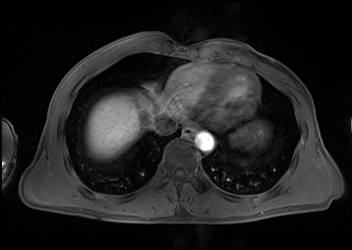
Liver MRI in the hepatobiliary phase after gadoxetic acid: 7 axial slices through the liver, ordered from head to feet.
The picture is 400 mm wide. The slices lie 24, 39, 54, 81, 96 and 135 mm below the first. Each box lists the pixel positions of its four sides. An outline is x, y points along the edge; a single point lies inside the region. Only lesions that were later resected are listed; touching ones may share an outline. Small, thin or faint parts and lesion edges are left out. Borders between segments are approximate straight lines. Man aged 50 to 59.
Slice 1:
Cuts S4, S7 and S8.
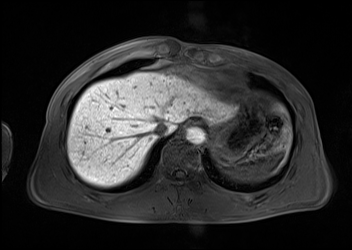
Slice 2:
Cuts S1, S2, S4, S7 and S8.
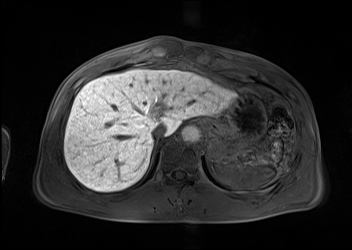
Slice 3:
Cuts S1, S2, S4, S7 and S8.
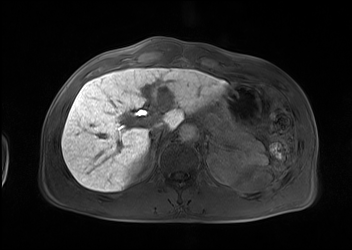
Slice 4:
Cuts S1, S3, S4, S7 and S8. Focal liver lesion at left=156, top=85, right=175, bottom=111, in S3, measuring 32 mm on this slice, darker than the surrounding parenchyma.
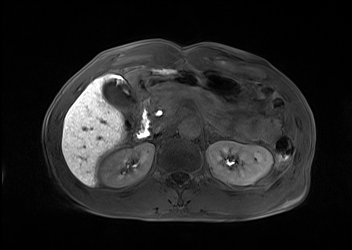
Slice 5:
Cuts S3, S5 and S6.
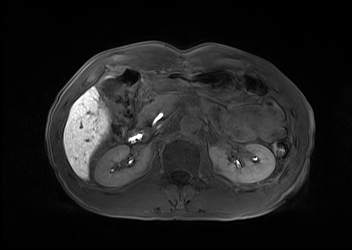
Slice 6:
Cuts S5 and S6.
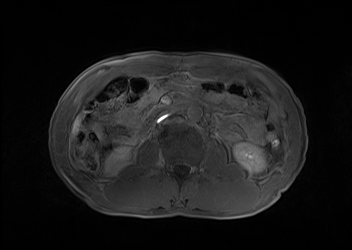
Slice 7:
Cuts the liver.
Overall: focal liver lesion in S2 and S3, up to 32 mm across; later resected. Histology of the resected specimen: hepatocellular carcinoma. Non-tumoral liver on pathology: fibrosis or cirrhosis.